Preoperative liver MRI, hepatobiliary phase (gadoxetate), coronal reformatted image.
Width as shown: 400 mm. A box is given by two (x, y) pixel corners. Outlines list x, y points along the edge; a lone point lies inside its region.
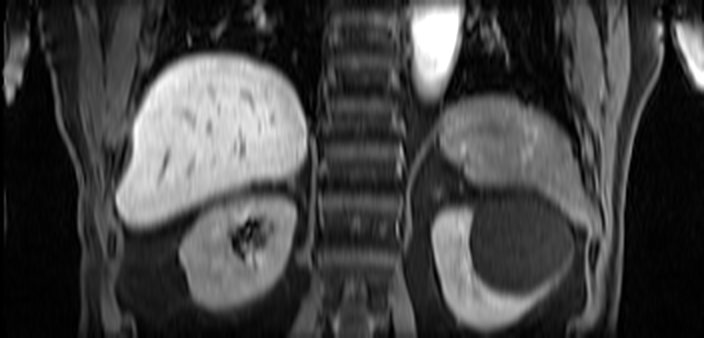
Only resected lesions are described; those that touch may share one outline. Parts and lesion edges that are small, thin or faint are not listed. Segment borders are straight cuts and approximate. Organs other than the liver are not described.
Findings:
- Segment V: outline (134, 132) (149, 132) (145, 157) (134, 157)
- Segment VI: outline (150, 132) (305, 132) (307, 146) (305, 157) (291, 175) (292, 184) (251, 184) (248, 189) (213, 194) (210, 200) (201, 200) (162, 226) (131, 231) (118, 215) (116, 191) (130, 159) (146, 157)
- Segment VII: outline (211, 53) (224, 53) (227, 58) (250, 58) (253, 63) (264, 63) (267, 69) (274, 69) (287, 80) (297, 96) (305, 131) (142, 131) (150, 122) (134, 120) (134, 117) (154, 80) (183, 58) (208, 58)
This slice passes through no resected lesion.